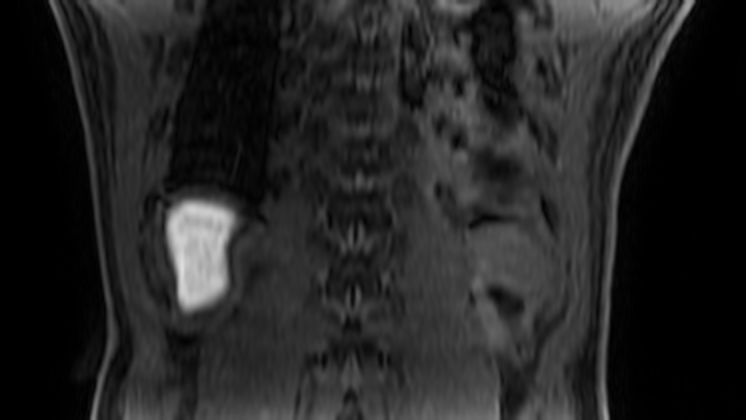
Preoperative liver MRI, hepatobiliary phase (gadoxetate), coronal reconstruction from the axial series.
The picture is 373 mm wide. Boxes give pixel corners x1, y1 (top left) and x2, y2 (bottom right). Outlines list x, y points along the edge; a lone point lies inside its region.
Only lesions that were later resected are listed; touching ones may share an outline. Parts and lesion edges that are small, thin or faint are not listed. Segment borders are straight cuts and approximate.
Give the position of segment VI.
x1=166 y1=212 x2=237 y2=307.
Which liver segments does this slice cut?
Segments VI and VII.
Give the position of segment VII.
x1=168 y1=200 x2=229 y2=211.
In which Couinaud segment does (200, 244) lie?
Segment VI.